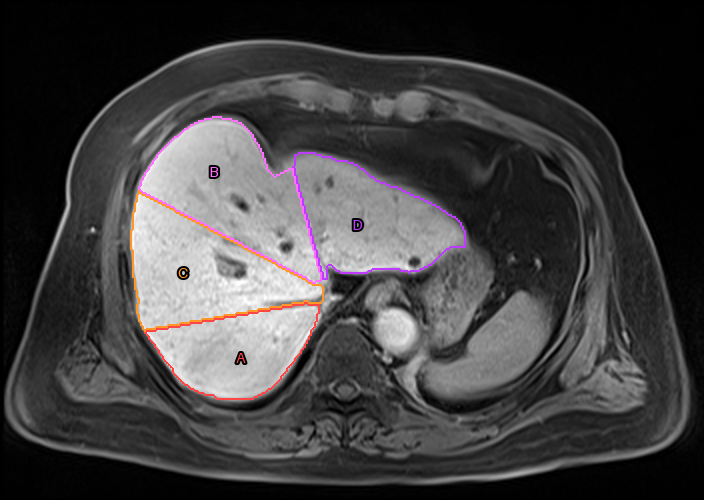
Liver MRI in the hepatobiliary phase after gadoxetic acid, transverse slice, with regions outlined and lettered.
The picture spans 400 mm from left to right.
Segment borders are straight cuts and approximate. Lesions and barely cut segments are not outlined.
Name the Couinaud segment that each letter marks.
A: segment VII (right posterior section, superior)
B: segment IV (left medial section)
C: segment VIII (right anterior section, superior)
D: segment II (left lateral section, superior)